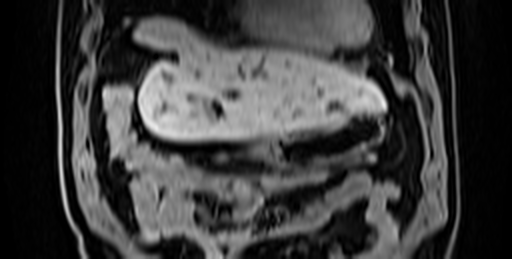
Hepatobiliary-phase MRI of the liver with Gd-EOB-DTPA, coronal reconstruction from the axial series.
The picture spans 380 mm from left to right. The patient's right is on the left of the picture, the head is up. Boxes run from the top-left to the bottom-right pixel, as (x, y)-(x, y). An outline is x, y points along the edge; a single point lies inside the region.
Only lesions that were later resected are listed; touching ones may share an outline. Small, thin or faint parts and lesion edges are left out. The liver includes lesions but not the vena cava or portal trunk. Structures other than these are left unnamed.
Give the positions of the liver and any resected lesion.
Liver: (132, 16)-(389, 145).
No lesion that was later resected is cut by this slice.